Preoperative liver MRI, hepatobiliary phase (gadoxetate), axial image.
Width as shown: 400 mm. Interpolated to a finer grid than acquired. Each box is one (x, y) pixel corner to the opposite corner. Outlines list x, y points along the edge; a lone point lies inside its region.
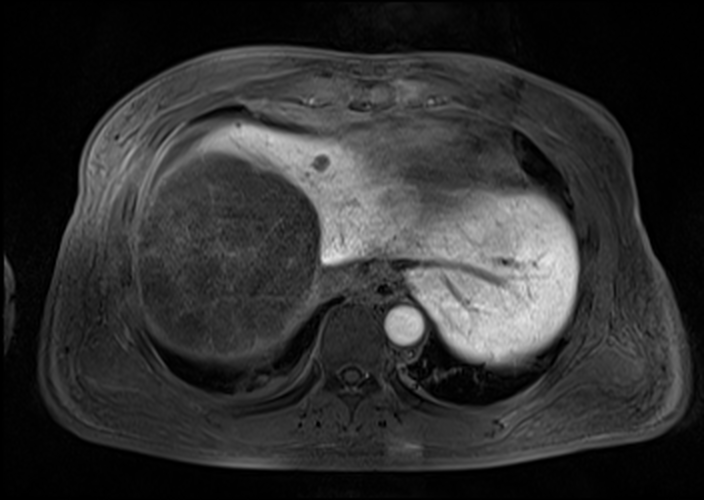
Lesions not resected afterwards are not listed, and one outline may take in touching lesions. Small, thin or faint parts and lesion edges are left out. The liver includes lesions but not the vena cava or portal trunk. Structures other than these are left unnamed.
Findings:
- Liver: (132, 122) to (579, 363)
- Liver lesion: (138, 150) to (321, 353); measuring 117 mm on this slice; hypointense relative to the liver